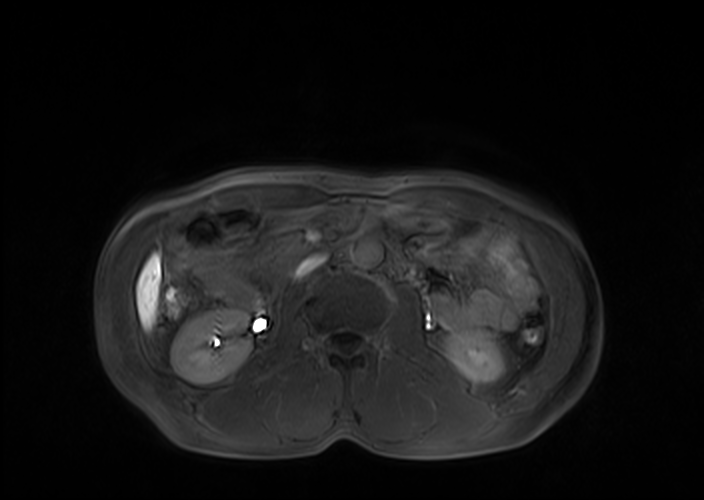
Gadoxetic acid (Gd-EOB-DTPA) enhanced liver MRI, hepatobiliary phase, axial slice.
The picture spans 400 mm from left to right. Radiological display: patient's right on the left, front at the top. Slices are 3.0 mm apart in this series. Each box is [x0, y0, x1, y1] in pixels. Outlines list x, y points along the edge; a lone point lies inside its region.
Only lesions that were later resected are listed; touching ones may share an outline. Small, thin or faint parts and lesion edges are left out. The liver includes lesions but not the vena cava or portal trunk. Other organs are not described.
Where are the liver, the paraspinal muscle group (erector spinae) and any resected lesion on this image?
The liver lies at outline 152,254 157,254 159,258 159,283 155,292 157,299 155,300 153,323 149,327 144,327 136,303 136,286 138,285 138,276. The right paraspinal muscle group (erector spinae) is seen at (295, 402). Left paraspinal muscle group (erector spinae): outline 384,360 415,372 424,382 481,400 487,406 481,427 465,439 453,441 424,441 424,436 419,433 405,439 372,433 362,425 356,409 354,380 358,372 377,374.
No resected lesion lies on this slice.